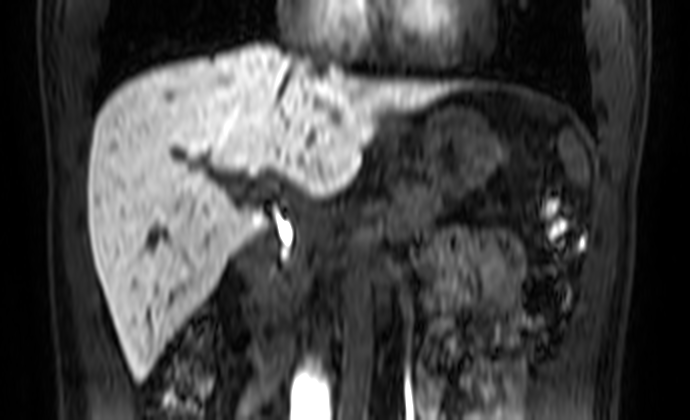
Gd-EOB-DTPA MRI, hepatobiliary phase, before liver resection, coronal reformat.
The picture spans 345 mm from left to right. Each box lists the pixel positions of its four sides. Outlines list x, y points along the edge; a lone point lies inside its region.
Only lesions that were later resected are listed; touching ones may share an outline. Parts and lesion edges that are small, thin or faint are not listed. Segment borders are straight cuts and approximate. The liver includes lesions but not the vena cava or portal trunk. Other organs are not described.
{"liver": "outline (249, 44) (266, 44) (317, 76) (483, 86) (379, 111) (351, 182) (332, 195) (305, 191) (281, 160) (199, 163) (195, 170) (261, 226) (135, 379) (90, 238) (94, 125) (106, 101) (151, 68)", "spleen": "outline (567, 128) (571, 129) (575, 137) (575, 142) (579, 145) (581, 154) (585, 157) (587, 178) (584, 183) (577, 183) (574, 179) (570, 178) (568, 165) (564, 162) (562, 133)"}
This slice passes through no resected lesion.